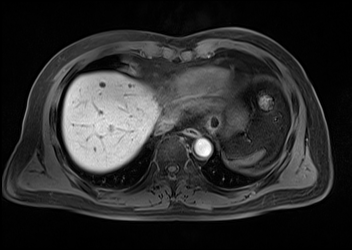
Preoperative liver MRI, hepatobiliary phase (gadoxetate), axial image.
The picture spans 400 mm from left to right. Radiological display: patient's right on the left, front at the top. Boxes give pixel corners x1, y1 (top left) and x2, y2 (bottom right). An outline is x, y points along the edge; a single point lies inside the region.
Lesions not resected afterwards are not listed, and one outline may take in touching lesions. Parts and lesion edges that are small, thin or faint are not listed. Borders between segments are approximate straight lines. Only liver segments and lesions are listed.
Segment IV: outline 95,72 115,72 140,82 151,93 159,106 159,114 155,122 150,124 74,83 74,80 77,77. Segment VII lies at outline 144,136 145,136 144,140 130,158 116,167 102,171 95,171 80,165 72,157 69,151 71,148 95,146 102,143. Segment VIII: outline 72,84 75,84 138,119 152,125 151,131 148,135 102,142 95,145 71,147 68,149 64,143 62,134 62,109 65,95.
No resected lesion lies on this slice.